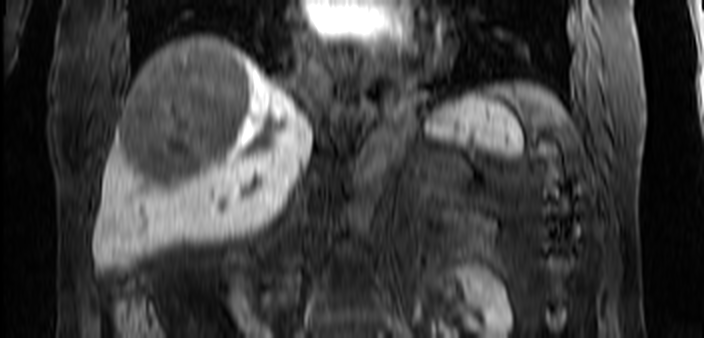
Gadoxetic acid (Gd-EOB-DTPA) enhanced liver MRI, hepatobiliary phase, coronal reformatted image.
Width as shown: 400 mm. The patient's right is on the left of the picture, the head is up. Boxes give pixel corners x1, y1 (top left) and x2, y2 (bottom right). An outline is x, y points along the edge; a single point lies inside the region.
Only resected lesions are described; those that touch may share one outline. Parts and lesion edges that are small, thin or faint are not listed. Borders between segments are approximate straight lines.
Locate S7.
x1=258 y1=79 x2=311 y2=168.
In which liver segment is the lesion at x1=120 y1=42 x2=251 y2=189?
S8.
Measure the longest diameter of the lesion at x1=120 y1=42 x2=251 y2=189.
About 90 mm.
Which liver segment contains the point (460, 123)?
S2.
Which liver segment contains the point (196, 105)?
S8.
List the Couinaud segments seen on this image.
S2, S5, S6, S7 and S8.
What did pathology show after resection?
Hepatocellular carcinoma.